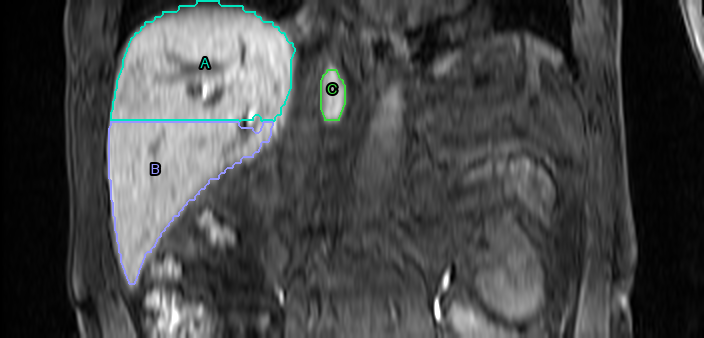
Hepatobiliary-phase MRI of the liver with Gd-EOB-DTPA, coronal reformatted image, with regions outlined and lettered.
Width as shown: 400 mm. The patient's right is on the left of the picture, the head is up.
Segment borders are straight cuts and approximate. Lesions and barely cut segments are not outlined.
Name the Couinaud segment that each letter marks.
A: segment VIII
B: segment V
C: segment I